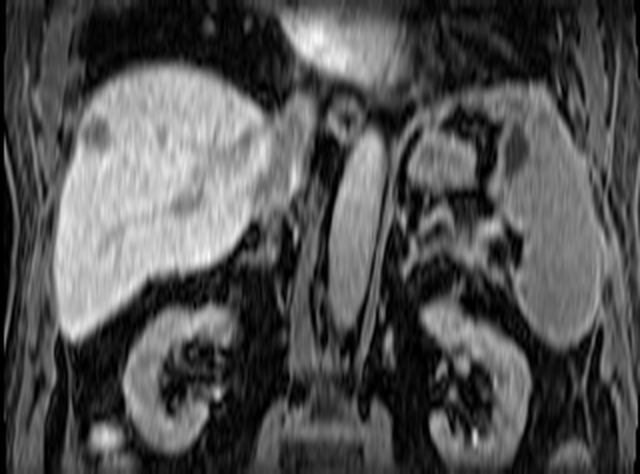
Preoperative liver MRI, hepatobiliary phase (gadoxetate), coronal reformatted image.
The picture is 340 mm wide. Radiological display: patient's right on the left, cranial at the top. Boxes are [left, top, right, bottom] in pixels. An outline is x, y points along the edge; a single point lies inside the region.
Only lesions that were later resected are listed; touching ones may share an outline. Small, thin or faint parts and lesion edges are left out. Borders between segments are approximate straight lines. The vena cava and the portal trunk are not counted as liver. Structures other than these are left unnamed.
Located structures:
- Liver: outline 137,66 190,66 193,72 206,72 209,79 220,79 223,86 255,106 269,139 269,156 257,172 243,235 227,251 224,262 216,269 185,269 182,275 149,275 145,288 101,322 94,335 71,341 58,314 60,199 78,149 80,120 103,86 and point (296, 175)
- Spleen: outline 525,112 557,113 575,153 577,182 591,199 595,294 587,327 576,341 549,341 534,327 518,294 530,251 528,238 504,215 504,192 530,162
- Lesion: outline 87,112 107,113 108,118 111,120 111,130 115,133 115,143 112,150 82,149 82,139 78,126 80,120 85,118; lying in segment VII, partly also segment VIII; longest diameter 24 mm here; darker than the surrounding parenchyma